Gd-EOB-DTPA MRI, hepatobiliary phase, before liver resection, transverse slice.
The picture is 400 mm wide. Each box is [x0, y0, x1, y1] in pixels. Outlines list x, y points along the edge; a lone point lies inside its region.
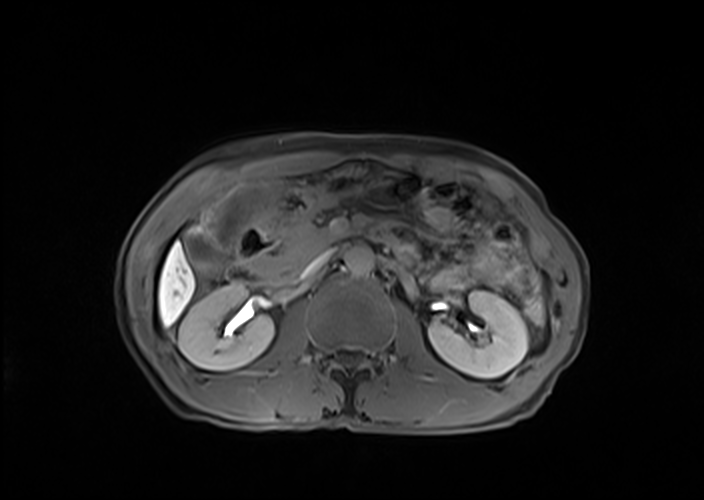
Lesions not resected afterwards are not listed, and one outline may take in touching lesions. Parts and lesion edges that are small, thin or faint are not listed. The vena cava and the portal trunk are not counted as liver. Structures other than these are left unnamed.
The liver is seen at box [160, 240, 195, 327] and point (226, 219). The right paraspinal muscle group occupies [200, 368, 341, 419]. The left paraspinal muscle group is seen at [356, 370, 499, 421].